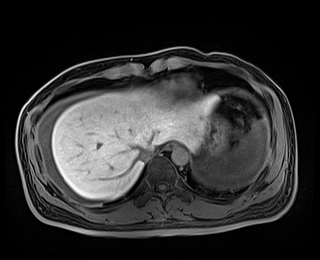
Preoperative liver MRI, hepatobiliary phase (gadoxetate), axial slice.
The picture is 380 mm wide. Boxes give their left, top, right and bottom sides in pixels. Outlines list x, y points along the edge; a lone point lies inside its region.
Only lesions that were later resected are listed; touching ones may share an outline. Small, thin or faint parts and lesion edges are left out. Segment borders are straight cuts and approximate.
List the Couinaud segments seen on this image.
Segments 2, 4, 7 and 8.
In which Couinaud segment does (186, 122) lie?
Segment 2.